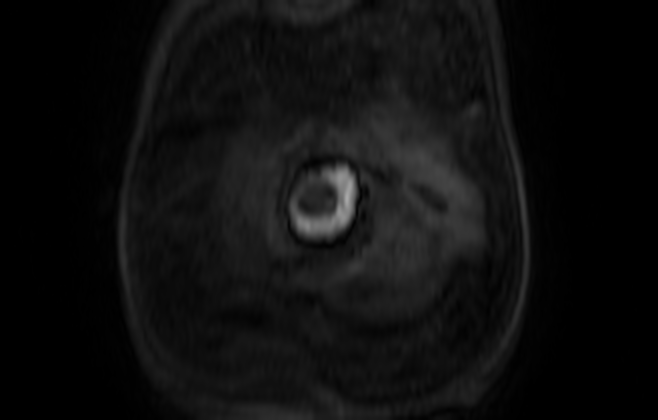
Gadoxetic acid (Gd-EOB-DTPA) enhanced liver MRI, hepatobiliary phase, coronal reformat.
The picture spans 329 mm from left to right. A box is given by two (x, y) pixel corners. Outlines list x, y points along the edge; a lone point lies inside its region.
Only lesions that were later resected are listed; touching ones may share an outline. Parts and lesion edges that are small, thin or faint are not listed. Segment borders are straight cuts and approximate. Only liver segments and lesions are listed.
S3 lies at outline (303, 180) (358, 180) (351, 202) (359, 206) (351, 210) (365, 214) (349, 219) (347, 222) (355, 226) (346, 231) (307, 231) (295, 227) (300, 221) (288, 217) (296, 214) (296, 197) (302, 194) (294, 185). Lesion: outline (303, 180) (320, 180) (333, 189) (335, 194) (331, 210) (335, 214) (330, 219) (305, 219) (300, 214) (302, 209) (298, 201) (306, 198) (300, 186), located in S3, measuring 24 mm on this slice, hypointense to the surrounding liver.